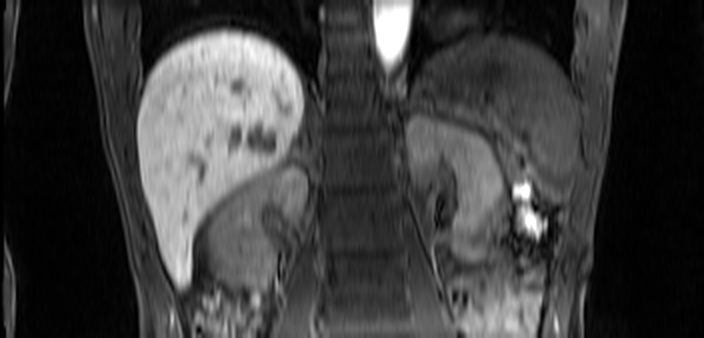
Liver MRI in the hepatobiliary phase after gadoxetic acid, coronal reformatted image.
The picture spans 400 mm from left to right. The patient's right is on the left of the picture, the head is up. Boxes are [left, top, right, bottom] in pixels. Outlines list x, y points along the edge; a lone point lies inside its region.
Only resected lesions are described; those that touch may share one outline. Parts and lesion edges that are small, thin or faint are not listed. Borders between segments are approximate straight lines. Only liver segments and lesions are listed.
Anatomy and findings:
- S6: outline 138,148 289,151 277,159 274,168 255,173 246,184 239,184 215,202 193,239 189,289 176,289 162,262 150,207 144,199
- S7: [136, 32, 305, 147]
- Lesion: [244, 121, 279, 152]; in S7; 22 mm across on this slice; hypointense to the surrounding liver